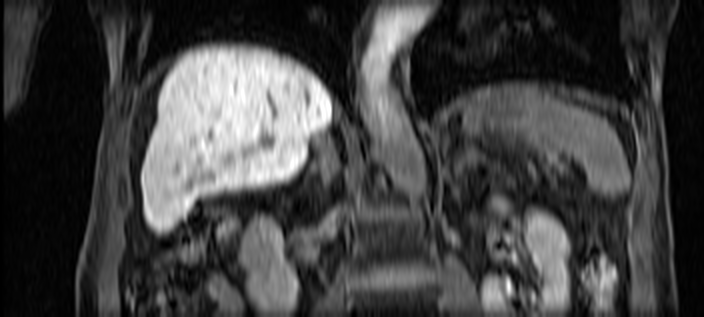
Preoperative liver MRI, hepatobiliary phase (gadoxetate), coronal reconstruction from the axial series.
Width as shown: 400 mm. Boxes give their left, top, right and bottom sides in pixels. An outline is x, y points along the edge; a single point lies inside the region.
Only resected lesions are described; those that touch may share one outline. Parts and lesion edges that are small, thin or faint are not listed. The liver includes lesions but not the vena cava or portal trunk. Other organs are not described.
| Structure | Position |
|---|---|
| liver | outline (209, 42) (256, 42) (259, 48) (284, 53) (323, 85) (331, 114) (325, 125) (307, 138) (303, 162) (288, 179) (199, 194) (167, 231) (156, 231) (144, 209) (142, 170) (158, 125) (158, 101) (168, 75) (184, 54) (206, 48) |
| spleen | outline (493, 90) (532, 90) (548, 100) (562, 100) (575, 111) (598, 116) (621, 149) (623, 188) (617, 194) (598, 194) (590, 188) (588, 175) (572, 154) (564, 147) (547, 147) (530, 126) (491, 126) (482, 101) |
No lesion that was later resected is cut by this slice.